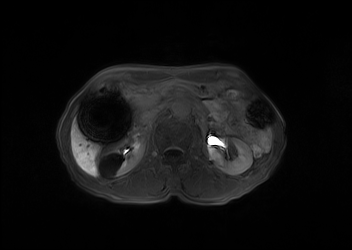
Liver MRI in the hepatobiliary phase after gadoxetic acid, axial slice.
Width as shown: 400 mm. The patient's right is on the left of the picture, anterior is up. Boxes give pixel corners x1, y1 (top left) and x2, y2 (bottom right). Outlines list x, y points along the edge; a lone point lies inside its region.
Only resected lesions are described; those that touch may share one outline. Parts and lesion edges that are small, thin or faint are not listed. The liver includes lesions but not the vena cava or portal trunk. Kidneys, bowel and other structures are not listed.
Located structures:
- Liver: outline 76,115 76,123 82,134 88,140 100,146 95,158 98,171 97,175 91,175 83,170 73,155 71,146 71,126
- Right paraspinal musculature: (144, 184)
- Left paraspinal musculature: x1=179 y1=167 x2=238 y2=197